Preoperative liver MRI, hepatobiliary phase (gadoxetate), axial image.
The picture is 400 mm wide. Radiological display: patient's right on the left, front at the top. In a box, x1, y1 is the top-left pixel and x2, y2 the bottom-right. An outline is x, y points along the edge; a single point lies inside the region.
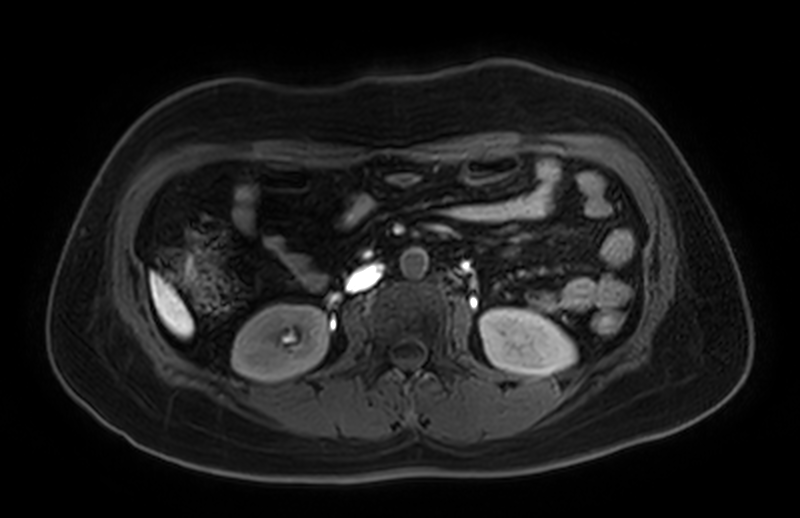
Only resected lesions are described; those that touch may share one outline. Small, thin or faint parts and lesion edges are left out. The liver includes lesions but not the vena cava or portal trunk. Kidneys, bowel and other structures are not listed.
Anatomy and findings:
- Liver: outline 152,276 159,278 168,288 173,290 173,293 183,304 185,311 189,314 191,318 191,331 187,335 182,335 174,331 158,311 154,296 152,295
- Right paraspinal musculature: x1=248 y1=376 x2=397 y2=439
- Left paraspinal musculature: x1=408 y1=376 x2=559 y2=439
No lesion that was later resected is cut by this slice.